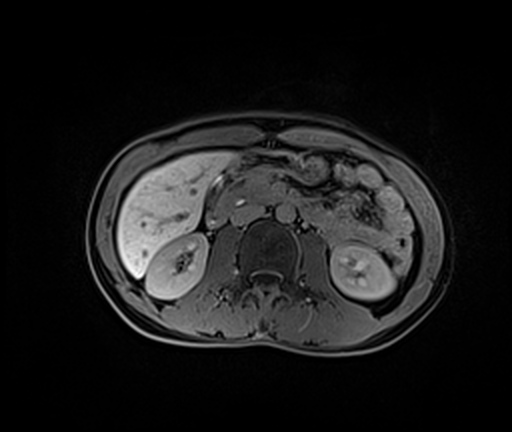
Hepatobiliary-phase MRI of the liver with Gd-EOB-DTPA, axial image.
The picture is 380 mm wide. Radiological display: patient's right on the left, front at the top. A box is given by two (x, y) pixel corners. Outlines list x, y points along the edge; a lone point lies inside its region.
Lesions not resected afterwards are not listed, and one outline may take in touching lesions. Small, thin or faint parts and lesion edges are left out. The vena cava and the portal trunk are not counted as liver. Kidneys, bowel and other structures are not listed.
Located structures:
- Liver: outline (220, 152) (229, 154) (229, 159) (215, 172) (209, 182) (203, 194) (201, 213) (195, 227) (166, 241) (151, 256) (143, 275) (136, 277) (126, 267) (118, 247) (120, 214) (132, 188) (148, 172) (170, 162) (194, 154)
- Right paraspinal muscle group (erector spinae): outline (210, 294) (215, 296) (216, 302) (225, 302) (228, 306) (249, 306) (252, 302) (255, 304) (257, 327) (247, 339) (228, 339) (219, 331) (217, 335) (194, 335) (178, 329) (164, 317) (166, 310) (173, 310) (186, 302) (205, 300)
- Left paraspinal muscle group (erector spinae): outline (282, 302) (292, 306) (301, 304) (316, 312) (320, 304) (340, 312) (357, 312) (371, 318) (375, 329) (367, 337) (347, 345) (324, 347) (315, 341) (290, 343) (272, 331) (272, 314)
No lesion that was later resected is cut by this slice.